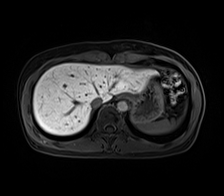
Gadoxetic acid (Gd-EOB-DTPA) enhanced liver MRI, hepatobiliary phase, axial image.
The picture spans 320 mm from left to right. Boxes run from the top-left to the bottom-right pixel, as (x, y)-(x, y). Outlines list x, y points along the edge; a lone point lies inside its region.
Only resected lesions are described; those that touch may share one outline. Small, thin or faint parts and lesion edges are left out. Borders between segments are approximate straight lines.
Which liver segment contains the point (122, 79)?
S2.
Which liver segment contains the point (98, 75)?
S4.
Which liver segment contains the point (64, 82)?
S8.
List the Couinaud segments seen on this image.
S1, S2, S4, S7 and S8.
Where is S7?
Outline (34, 97) (89, 103) (90, 111) (88, 120) (86, 124) (76, 132) (70, 134) (51, 133) (45, 130) (36, 119) (33, 105).
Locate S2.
Outline (111, 65) (119, 65) (132, 70) (150, 69) (158, 72) (158, 74) (156, 73) (151, 75) (143, 88) (138, 92) (133, 93) (124, 91) (116, 94) (111, 94) (108, 92) (110, 79) (109, 66).